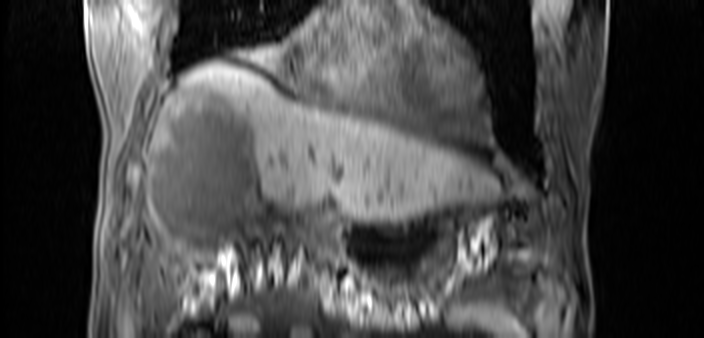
Gadoxetic acid (Gd-EOB-DTPA) enhanced liver MRI, hepatobiliary phase, coronal reformat.
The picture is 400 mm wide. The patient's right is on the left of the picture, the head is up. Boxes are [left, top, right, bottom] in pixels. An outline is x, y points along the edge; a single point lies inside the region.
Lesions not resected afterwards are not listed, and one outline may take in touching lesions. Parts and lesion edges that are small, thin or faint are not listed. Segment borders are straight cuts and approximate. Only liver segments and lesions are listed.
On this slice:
- Couinaud segment II: outline 335,116 360,116 362,121 382,121 385,127 394,127 409,137 424,137 427,143 435,143 437,148 450,148 462,158 470,158 489,178 349,179 354,138 340,120 334,120
- Couinaud segment III: outline 347,179 490,179 495,180 497,188 488,200 453,200 450,205 417,210 414,216 398,216 396,221 365,221 363,216 338,215 336,191 342,180
- Couinaud segment IV: outline 268,80 281,91 287,106 324,111 334,121 340,121 353,138 347,178 341,180 335,194 329,194 326,200 321,200 310,210 268,199
- Couinaud segment V: outline 147,179 267,180 267,199 258,210 251,212 251,220 243,223 245,230 233,231 228,242 217,242 214,247 183,247 172,237 163,237 158,226 150,225 154,212 144,204
- Couinaud segment VIII: outline 207,58 230,58 265,75 267,179 148,178 146,154 152,151 154,128 162,114 158,107 168,98 168,91 176,88 180,70
- Liver lesion: outline 203,90 223,96 209,106 230,106 251,122 267,175 265,204 251,207 250,221 235,223 228,242 173,237 158,225 148,183 152,154 168,130 162,122 181,106 196,106; in Couinaud segments V and VIII; 88 mm across on this slice; hypointense to the surrounding liver